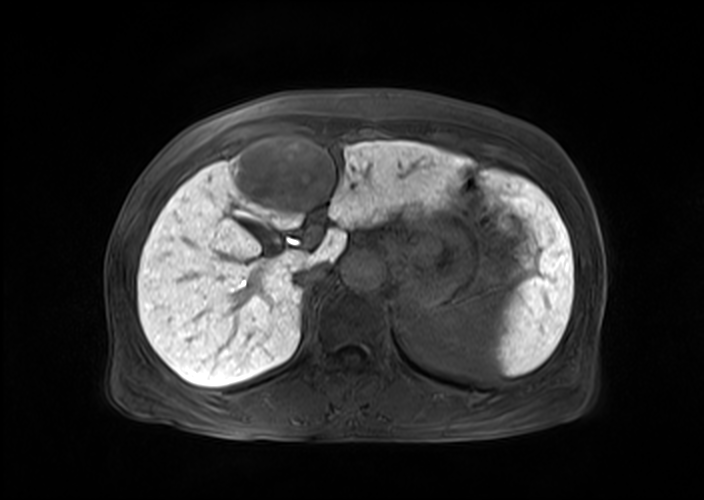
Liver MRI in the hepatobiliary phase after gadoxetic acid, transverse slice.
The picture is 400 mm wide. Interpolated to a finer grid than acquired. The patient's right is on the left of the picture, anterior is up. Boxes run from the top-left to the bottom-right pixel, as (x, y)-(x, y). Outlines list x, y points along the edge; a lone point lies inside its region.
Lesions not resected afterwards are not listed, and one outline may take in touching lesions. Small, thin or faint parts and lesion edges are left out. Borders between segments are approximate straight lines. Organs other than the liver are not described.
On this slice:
- Segment I (caudate lobe): outline (330, 228) (343, 228) (347, 236) (343, 251) (333, 261) (318, 261) (311, 264) (311, 269) (301, 271) (290, 271) (290, 268) (280, 261) (278, 254) (281, 254) (282, 250) (305, 250) (308, 254) (315, 252)
- Segment III (left lateral section, inferior): outline (378, 140) (417, 142) (469, 156) (473, 163) (461, 170) (459, 183) (439, 207) (398, 207) (386, 213) (375, 225) (362, 223) (342, 227) (328, 212) (346, 171) (344, 152) (348, 146) and outline (490, 168) (527, 178) (549, 198) (567, 230) (573, 258) (573, 301) (563, 335) (537, 367) (521, 375) (504, 375) (498, 344) (506, 335) (510, 296) (522, 282) (540, 273) (540, 252) (526, 222) (488, 189) (482, 172)
- Segment IV (left medial section): outline (268, 136) (307, 136) (323, 146) (337, 164) (337, 185) (333, 193) (319, 207) (306, 211) (303, 221) (293, 229) (276, 229) (253, 211) (242, 209) (206, 169) (212, 164) (233, 160) (246, 146)
- Segment V (right anterior section, inferior): outline (204, 168) (241, 208) (230, 205) (227, 215) (261, 244) (262, 256) (277, 256) (287, 267) (138, 275) (144, 246) (158, 216) (170, 198)
- Segment VI (right posterior section, inferior): outline (274, 268) (289, 268) (291, 283) (299, 290) (299, 339) (285, 361) (233, 383) (200, 385) (172, 369) (150, 343) (140, 321) (138, 276)
- Liver lesion: outline (268, 136) (307, 136) (331, 154) (337, 164) (337, 185) (321, 205) (309, 211) (282, 215) (275, 209) (248, 205) (238, 197) (230, 179) (232, 162) (248, 146); located in segment IV; 62 mm across on this slice; hypointense to the surrounding liver